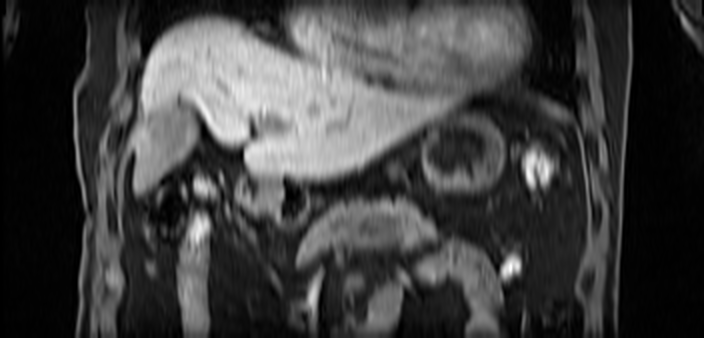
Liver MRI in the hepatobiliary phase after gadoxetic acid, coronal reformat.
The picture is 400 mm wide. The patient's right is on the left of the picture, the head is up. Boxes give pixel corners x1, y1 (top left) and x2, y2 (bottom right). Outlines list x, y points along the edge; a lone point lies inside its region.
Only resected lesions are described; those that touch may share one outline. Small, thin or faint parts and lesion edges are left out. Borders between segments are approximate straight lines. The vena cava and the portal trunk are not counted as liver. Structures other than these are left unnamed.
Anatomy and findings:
- Liver: outline 181,21 240,21 245,32 305,69 373,85 395,100 453,104 433,120 411,126 408,136 368,163 334,179 253,179 244,167 244,149 213,147 210,128 195,115 197,141 181,162 150,189 134,194 132,138 138,130 146,59 154,43